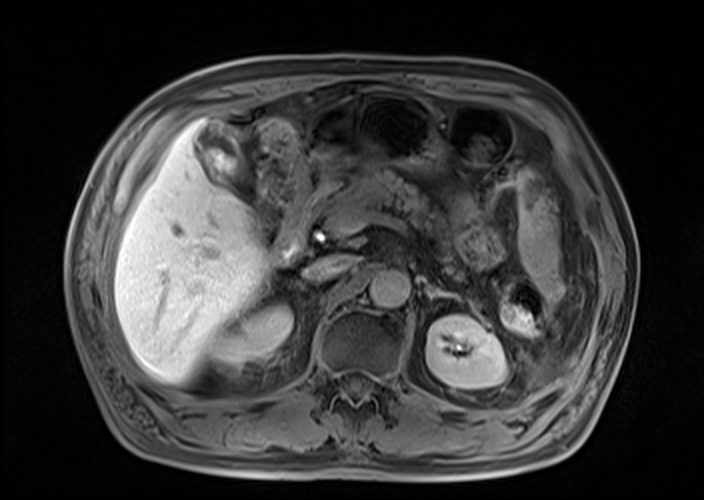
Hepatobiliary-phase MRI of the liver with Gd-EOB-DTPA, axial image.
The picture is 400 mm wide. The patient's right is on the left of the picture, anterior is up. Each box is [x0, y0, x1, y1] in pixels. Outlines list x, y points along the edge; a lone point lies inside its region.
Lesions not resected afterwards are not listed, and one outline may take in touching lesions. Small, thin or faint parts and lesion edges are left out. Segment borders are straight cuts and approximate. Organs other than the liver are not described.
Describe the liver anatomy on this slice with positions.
Couinaud segment V occupies [116, 128, 261, 281]. Couinaud segment VI occupies [114, 282, 257, 381].
This slice passes through no resected lesion.